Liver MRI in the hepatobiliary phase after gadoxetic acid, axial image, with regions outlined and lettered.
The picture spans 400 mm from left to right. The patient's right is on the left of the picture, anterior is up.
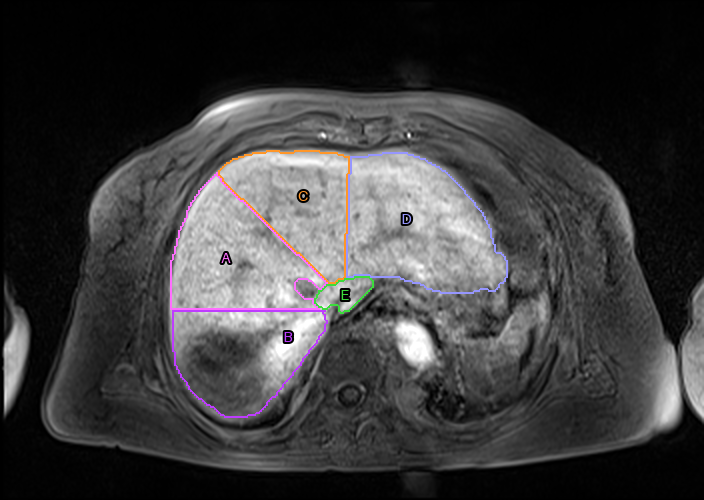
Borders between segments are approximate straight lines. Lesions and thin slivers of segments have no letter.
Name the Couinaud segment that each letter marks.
A: Couinaud segment VIII
B: Couinaud segment VII
C: Couinaud segment IV
D: Couinaud segment II
E: Couinaud segment I